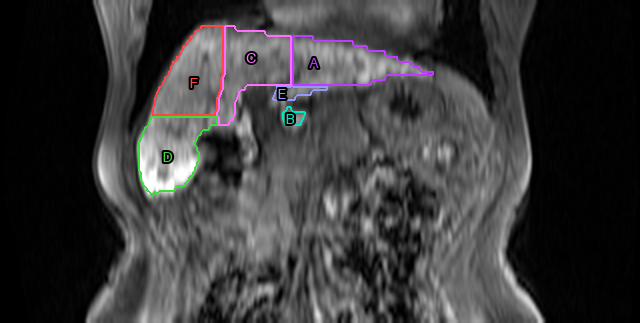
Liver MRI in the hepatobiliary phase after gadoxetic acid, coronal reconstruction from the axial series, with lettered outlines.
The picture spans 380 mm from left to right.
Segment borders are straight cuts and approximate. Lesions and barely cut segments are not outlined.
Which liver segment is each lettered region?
A: segment II (left lateral section, superior)
B: segment I (caudate lobe)
C: segment IV (left medial section)
D: segment V (right anterior section, inferior)
E: segment III (left lateral section, inferior)
F: segment VIII (right anterior section, superior)